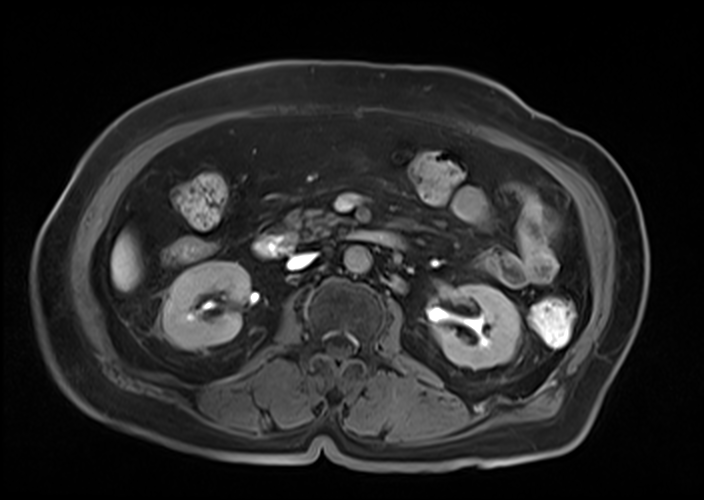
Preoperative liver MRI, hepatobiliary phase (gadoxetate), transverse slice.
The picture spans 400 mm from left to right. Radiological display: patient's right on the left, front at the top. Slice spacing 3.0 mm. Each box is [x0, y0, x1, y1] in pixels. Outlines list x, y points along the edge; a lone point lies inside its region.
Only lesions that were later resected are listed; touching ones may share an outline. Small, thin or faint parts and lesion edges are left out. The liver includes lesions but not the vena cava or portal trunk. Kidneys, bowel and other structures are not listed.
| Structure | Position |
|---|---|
| liver | outline 122,230 127,230 141,258 137,281 125,291 116,287 112,277 112,248 |
| right back muscle group (paraspinal) | outline 268,362 285,362 295,366 300,374 319,378 319,399 309,410 307,421 295,427 278,427 268,421 257,429 236,429 222,425 202,409 200,396 206,388 247,376 |
| left back muscle group (paraspinal) | outline 378,372 413,380 463,402 467,412 465,423 435,439 391,443 387,429 380,429 373,435 362,435 350,429 346,425 348,410 344,405 344,394 352,384 359,384 |